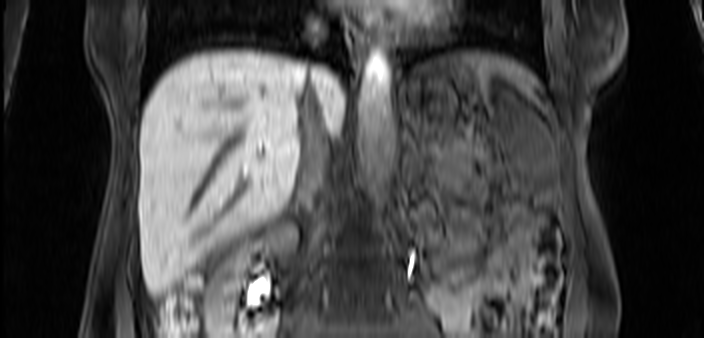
Gadoxetic acid (Gd-EOB-DTPA) enhanced liver MRI, hepatobiliary phase, coronal reformatted image.
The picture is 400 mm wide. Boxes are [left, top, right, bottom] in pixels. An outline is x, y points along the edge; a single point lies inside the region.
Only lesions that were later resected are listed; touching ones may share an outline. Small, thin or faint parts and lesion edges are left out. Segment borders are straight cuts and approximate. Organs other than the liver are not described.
S1 lies at (331, 93). S6 lies at (185, 209). S7 lies at (236, 106).